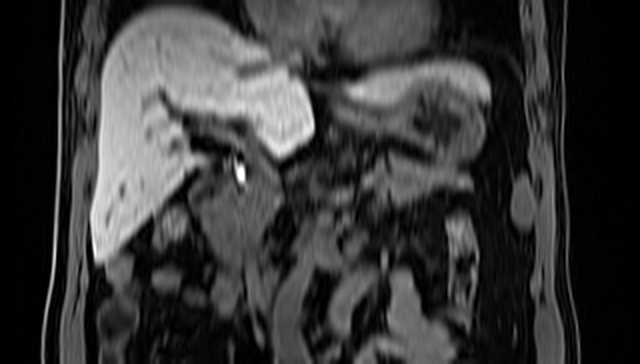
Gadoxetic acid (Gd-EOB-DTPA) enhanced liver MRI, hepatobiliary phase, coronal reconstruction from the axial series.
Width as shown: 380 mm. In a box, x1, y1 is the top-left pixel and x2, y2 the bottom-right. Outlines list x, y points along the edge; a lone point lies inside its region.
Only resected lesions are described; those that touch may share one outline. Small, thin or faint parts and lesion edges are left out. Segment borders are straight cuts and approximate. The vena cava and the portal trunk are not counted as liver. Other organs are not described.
{"liver": "outline 143,10 214,10 232,35 269,51 271,66 318,76 323,84 307,86 313,135 298,141 290,156 275,156 254,135 252,115 211,115 201,135 189,137 195,155 209,165 185,171 165,205 155,206 108,262 97,262 90,213 102,155 102,72 114,36 and outline 435,61 468,61 471,66 478,66 491,82 491,99 483,105 480,100 469,100 466,95 451,95 448,85 409,85 410,95 385,95 382,100 353,100 342,89 347,76 368,76 371,71 408,71 411,66 432,66", "spleen": "outline 521,177 525,178 529,188 533,208 529,221 516,221 516,218 512,216 514,193"}